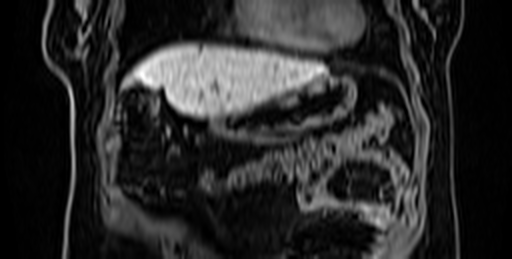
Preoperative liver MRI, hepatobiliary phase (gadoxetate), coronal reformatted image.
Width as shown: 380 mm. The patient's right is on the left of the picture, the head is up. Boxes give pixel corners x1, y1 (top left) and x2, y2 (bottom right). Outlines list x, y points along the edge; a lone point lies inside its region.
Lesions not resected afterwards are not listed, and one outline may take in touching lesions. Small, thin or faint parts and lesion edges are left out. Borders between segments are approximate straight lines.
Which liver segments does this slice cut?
Couinaud segments II, III and IV.
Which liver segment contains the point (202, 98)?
Couinaud segment III.
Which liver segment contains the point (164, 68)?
Couinaud segment IV.
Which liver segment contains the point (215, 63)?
Couinaud segment II.
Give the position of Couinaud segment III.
Outline 175,81 305,83 298,88 279,92 276,96 269,96 259,104 253,104 251,108 241,108 239,112 219,112 217,116 194,116 192,112 180,112 168,99 166,86 172,85.
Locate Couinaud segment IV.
Outline 170,45 203,45 197,53 192,72 181,76 172,84 167,84 165,88 151,88 140,80 132,79 136,65 140,65 152,53 168,49.